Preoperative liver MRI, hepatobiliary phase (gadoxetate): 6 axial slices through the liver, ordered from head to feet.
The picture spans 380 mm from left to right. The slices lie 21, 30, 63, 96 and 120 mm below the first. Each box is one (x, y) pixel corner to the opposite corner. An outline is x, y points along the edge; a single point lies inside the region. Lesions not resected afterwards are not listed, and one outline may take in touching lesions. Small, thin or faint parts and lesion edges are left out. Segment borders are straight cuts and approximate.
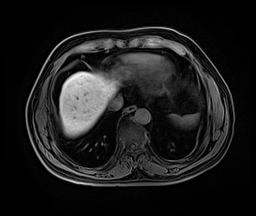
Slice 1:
Seen here: segments II, IV, VII and VIII.
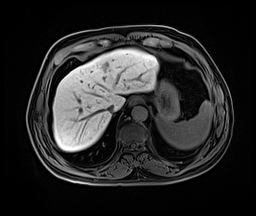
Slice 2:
Seen here: segments I, II, IV, VII and VIII. Liver lesion at (101, 62) to (109, 72), lying in segment II, longest diameter 17 mm here, hypointense relative to the liver.
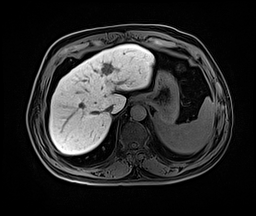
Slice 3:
Seen here: segments I, II, IV, VII and VIII. Liver lesion at (101, 63) to (113, 75), lying in segment II, measuring 21 mm on this slice, hypointense to the surrounding liver.
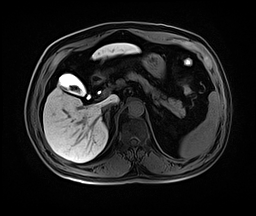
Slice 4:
Seen here: segments I, III, V and VI.
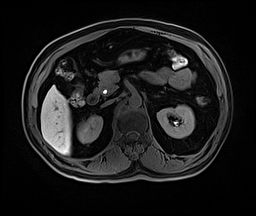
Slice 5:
Seen here: segments V and VI.
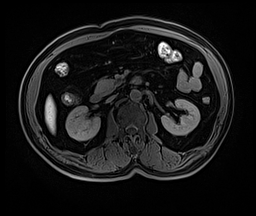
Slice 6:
Seen here: the liver.
Impression: liver lesion in segment II, up to 21 mm across; later resected. Pathology result on record: intrahepatic cholangiocarcinoma. Non-tumoral liver on pathology: fibrosis or cirrhosis.